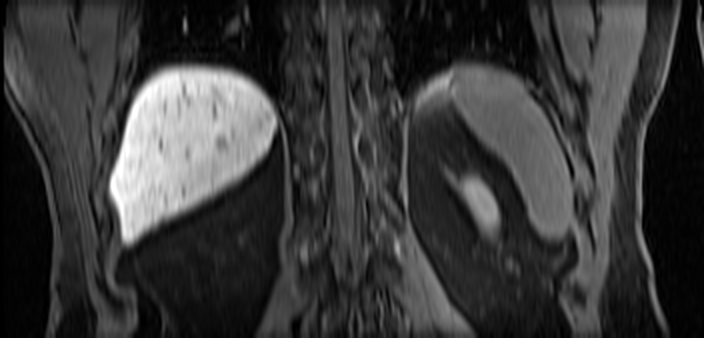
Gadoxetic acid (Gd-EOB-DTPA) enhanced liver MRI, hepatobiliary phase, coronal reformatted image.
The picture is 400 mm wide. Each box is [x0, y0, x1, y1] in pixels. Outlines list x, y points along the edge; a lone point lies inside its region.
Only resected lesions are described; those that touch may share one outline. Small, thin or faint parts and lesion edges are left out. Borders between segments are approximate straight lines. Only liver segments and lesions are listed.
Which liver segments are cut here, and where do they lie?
Segment VI lies at outline 129,116 275,116 275,130 265,157 240,184 225,189 214,200 203,200 184,216 172,216 170,221 151,226 138,242 127,247 118,236 120,217 108,196. Segment VII lies at outline 171,63 216,63 219,69 244,74 269,96 275,115 130,115 138,91 144,90 154,75 162,74.